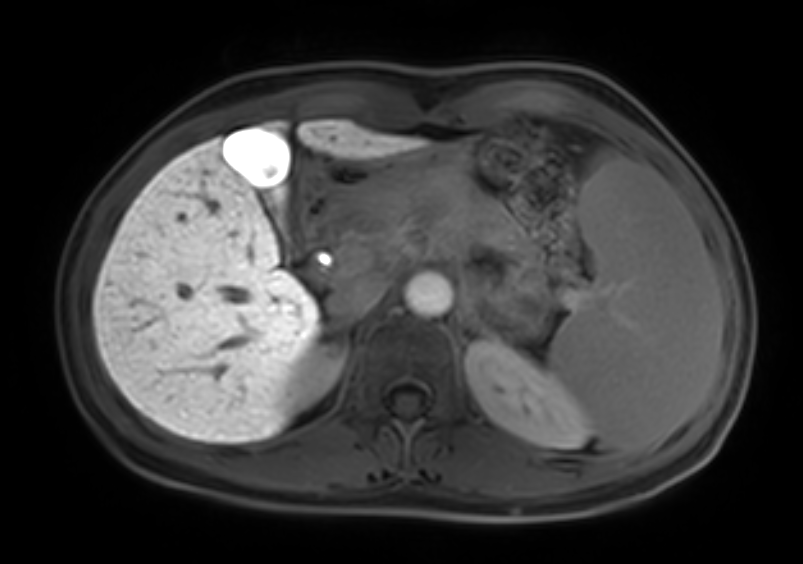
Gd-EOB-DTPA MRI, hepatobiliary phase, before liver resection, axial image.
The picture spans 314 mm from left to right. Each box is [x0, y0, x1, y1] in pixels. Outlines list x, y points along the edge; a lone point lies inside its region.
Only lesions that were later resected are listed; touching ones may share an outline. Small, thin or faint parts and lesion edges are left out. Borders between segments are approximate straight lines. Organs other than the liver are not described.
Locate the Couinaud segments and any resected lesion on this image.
Couinaud segment III occupies outline 327,119 349,121 371,132 411,138 418,143 411,148 382,156 339,156 311,146 300,135 300,128 305,123. Couinaud segment V is seen at outline 202,145 214,149 256,201 274,237 278,267 313,304 93,310 102,265 128,210 163,168. Couinaud segment VI lies at outline 293,305 314,305 316,323 287,384 284,420 265,437 239,442 183,435 137,408 103,360 93,316 93,311 110,310.